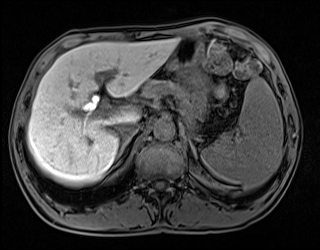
Gd-EOB-DTPA MRI, hepatobiliary phase, before liver resection, axial slice.
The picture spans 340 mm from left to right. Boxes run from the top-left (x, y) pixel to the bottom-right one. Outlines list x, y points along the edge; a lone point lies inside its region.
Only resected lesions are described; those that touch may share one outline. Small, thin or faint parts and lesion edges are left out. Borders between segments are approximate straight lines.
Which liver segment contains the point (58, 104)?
Segment V.
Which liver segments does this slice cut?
Segments I, III, IV, V and VI.